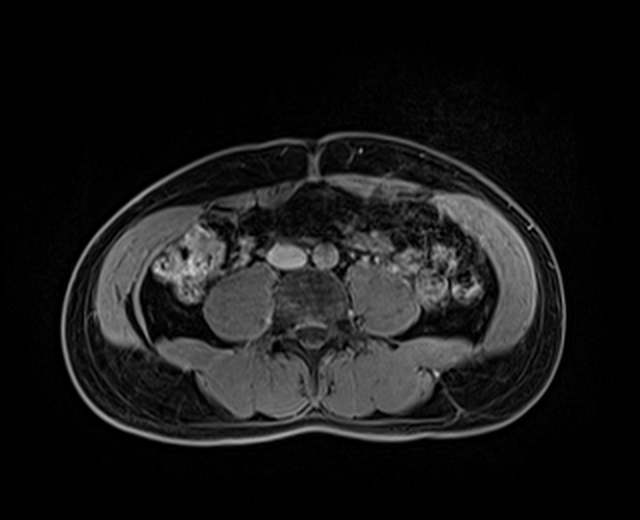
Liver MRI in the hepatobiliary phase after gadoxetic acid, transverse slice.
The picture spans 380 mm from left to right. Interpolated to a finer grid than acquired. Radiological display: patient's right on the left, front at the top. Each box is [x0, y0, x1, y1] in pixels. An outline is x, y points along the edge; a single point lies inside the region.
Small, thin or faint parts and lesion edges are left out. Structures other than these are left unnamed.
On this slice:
- Right paraspinal muscle group: outline 240,354 259,356 268,362 285,358 299,364 303,368 303,407 293,413 270,413 263,407 242,413 224,403 204,385 204,376 218,364 229,362
- Left paraspinal muscle group: outline 372,352 425,372 429,376 429,389 415,403 397,409 380,409 374,405 361,413 346,413 330,407 320,397 324,370 342,356 359,358